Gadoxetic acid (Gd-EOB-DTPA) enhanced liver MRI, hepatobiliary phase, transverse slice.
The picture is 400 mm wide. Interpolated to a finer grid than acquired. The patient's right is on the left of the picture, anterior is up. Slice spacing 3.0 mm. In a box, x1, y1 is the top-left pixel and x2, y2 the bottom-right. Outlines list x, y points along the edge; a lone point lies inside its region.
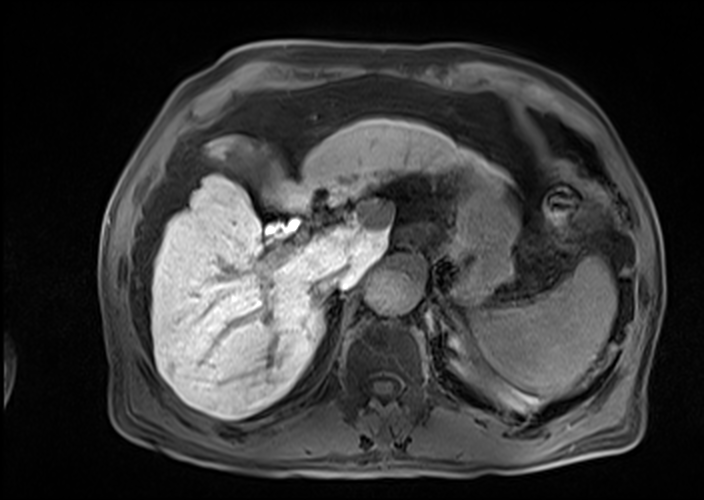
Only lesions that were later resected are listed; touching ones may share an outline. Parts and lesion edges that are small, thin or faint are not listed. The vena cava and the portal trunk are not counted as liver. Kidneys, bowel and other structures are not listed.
The liver occupies outline 210,176 245,192 266,252 299,248 303,256 316,234 345,226 346,214 360,202 393,202 387,247 351,287 340,289 343,269 309,280 309,303 321,331 291,387 275,401 233,419 192,407 174,391 158,369 152,335 154,272 166,228 190,209 192,196 and outline 364,120 397,120 425,126 473,154 477,161 445,169 392,171 368,183 339,207 320,205 311,191 309,203 303,209 288,209 274,201 282,184 290,180 298,184 304,181 304,164 324,140. The spleen occupies outline 592,258 603,260 613,282 613,315 595,357 567,385 551,393 502,377 484,357 474,337 474,322 500,308 545,304 564,289 576,268. The hepatic lesion occupies outline 374,198 383,198 389,202 391,219 387,227 379,231 360,229 356,219 356,208 360,202 373,200, 22 mm across on this slice, darker than the surrounding parenchyma.